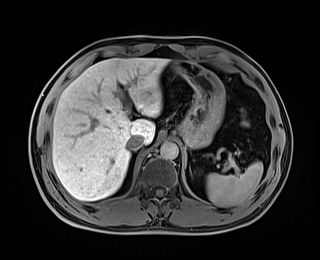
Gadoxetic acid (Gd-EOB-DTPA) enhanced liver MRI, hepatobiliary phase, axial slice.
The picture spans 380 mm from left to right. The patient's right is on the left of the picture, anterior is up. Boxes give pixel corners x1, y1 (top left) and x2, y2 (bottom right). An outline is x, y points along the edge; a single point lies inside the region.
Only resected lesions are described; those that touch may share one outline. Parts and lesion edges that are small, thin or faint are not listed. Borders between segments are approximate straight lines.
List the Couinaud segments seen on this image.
Segments 1, 3, 4, 7 and 8.
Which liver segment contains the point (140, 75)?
Segment 3.
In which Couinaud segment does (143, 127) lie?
Segment 1.
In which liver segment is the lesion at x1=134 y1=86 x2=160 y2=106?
Segment 3.
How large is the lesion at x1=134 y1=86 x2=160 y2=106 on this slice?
About 32 mm.